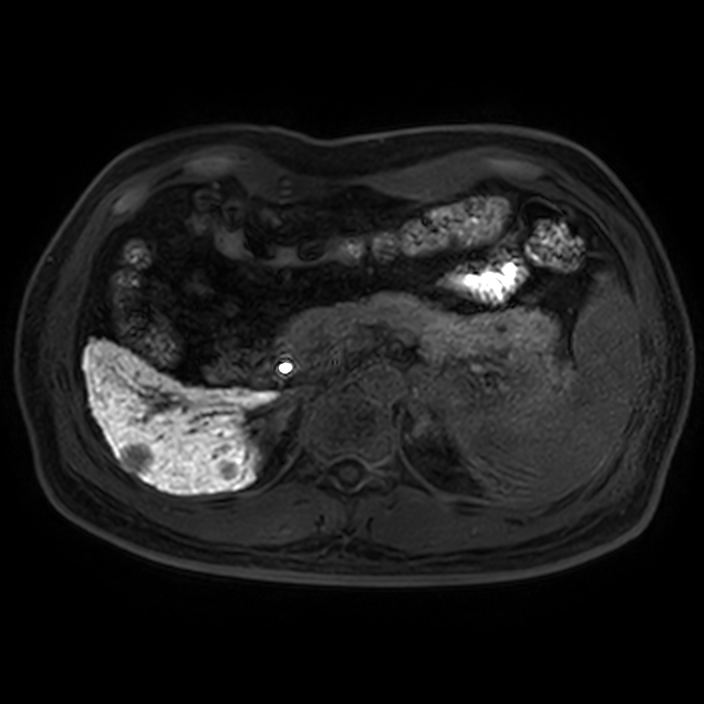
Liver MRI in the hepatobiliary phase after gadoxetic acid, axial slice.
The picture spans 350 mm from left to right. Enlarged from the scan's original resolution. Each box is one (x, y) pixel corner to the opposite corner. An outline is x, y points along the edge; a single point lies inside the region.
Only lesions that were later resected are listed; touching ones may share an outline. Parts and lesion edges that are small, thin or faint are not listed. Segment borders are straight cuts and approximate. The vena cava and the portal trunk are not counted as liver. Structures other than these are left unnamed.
The liver is seen at outline 92,342 113,344 166,380 198,392 281,394 283,397 268,399 241,418 255,450 251,479 239,489 207,497 176,495 148,483 128,467 114,453 90,405 84,352. The spleen is seen at outline 602,278 617,280 635,320 635,379 623,427 605,457 571,489 547,501 508,501 478,477 448,433 448,416 493,414 520,386 559,390 567,384 578,371 574,336 580,312.
No resected lesion lies on this slice.